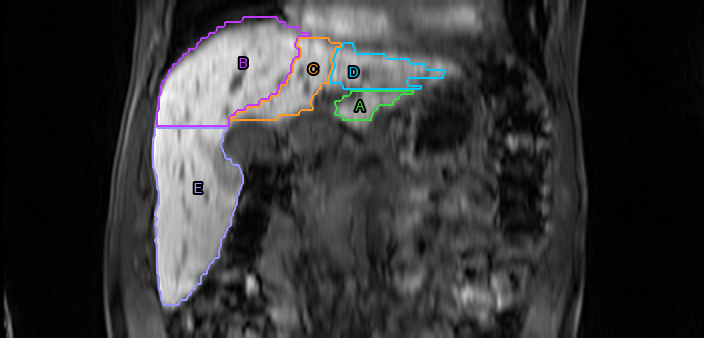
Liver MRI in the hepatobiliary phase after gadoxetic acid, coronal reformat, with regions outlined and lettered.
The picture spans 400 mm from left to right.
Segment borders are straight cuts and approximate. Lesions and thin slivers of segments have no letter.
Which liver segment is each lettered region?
A: segment III (left lateral section, inferior)
B: segment VIII (right anterior section, superior)
C: segment IV (left medial section)
D: segment II (left lateral section, superior)
E: segment V (right anterior section, inferior)